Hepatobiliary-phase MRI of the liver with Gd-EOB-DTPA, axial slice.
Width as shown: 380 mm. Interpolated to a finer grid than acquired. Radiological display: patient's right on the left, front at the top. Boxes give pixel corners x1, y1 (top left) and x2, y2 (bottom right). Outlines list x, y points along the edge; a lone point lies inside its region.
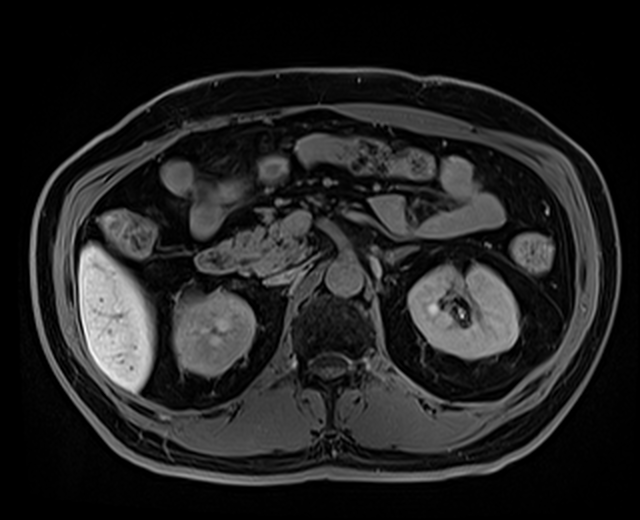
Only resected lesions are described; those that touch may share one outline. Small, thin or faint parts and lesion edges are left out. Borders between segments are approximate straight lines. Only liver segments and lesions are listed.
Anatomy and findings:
- S5: outline 90,246 101,250 135,284 151,323 88,343 80,311 78,274 80,256
- S6: outline 148,324 151,324 151,365 141,387 132,391 116,383 96,363 88,344
This slice passes through no resected lesion.